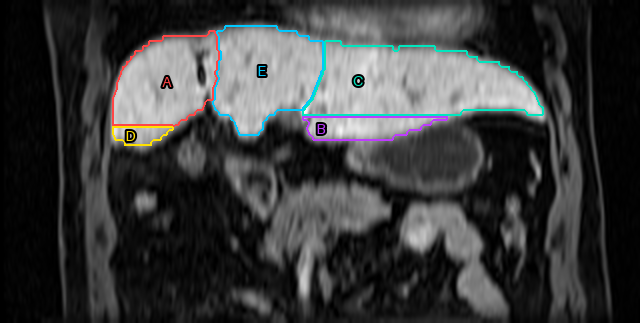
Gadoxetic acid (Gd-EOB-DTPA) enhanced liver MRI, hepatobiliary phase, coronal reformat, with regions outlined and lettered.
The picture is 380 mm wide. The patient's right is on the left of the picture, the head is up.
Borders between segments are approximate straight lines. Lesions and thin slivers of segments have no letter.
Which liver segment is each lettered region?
A: Couinaud segment VIII
B: Couinaud segment III
C: Couinaud segment II
D: Couinaud segment V
E: Couinaud segment IV